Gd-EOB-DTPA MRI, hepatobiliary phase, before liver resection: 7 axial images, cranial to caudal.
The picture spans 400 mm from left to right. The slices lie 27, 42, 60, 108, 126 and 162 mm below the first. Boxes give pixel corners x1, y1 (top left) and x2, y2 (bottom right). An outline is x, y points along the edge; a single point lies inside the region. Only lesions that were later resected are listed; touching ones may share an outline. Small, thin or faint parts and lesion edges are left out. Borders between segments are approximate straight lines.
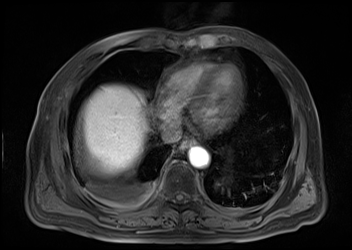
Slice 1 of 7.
Shows Couinaud segments IV, VII and VIII.
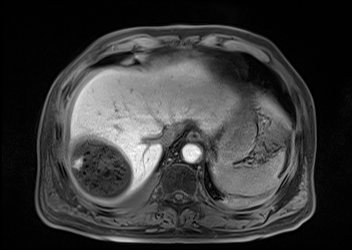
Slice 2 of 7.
Shows Couinaud segments II, IV, VII and VIII. Hepatic lesion at x1=69 y1=134 x2=132 y2=200, located in Couinaud segment VII, 84 mm across on this slice, darker than the surrounding parenchyma.
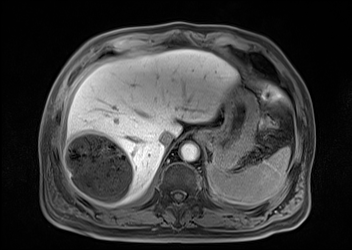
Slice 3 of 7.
Shows Couinaud segments I, II, IV, VII and VIII. Hepatic lesion at x1=64 y1=130 x2=134 y2=204, lying in Couinaud segment VII, measuring 93 mm on this slice, darker than the surrounding parenchyma.
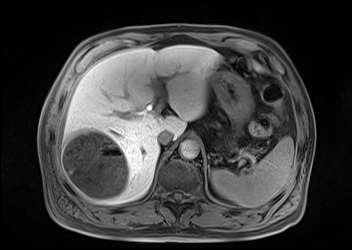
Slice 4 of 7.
Shows Couinaud segments I, III, IV, VII and VIII. Hepatic lesion at x1=61 y1=128 x2=128 y2=200, in Couinaud segment VII with extension into Couinaud segment VIII, 89 mm across on this slice, hypointense to the surrounding liver.
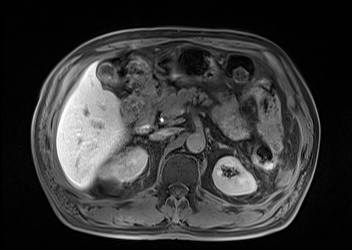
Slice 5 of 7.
Shows Couinaud segments V and VI.
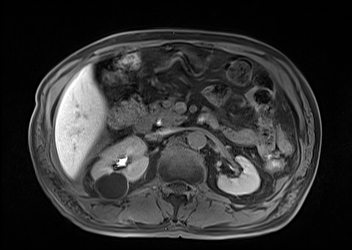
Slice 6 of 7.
Shows Couinaud segments V and VI.
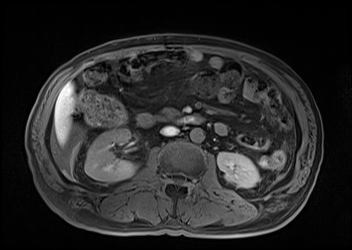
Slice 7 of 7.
Shows the liver.
Impression: hepatic lesion in Couinaud segment VII with extension into Couinaud segment VI, up to 93 mm across; later resected. Pathology result on record: solitary necrotic nodules of the liver. Non-tumoral liver on pathology: hepatitis.